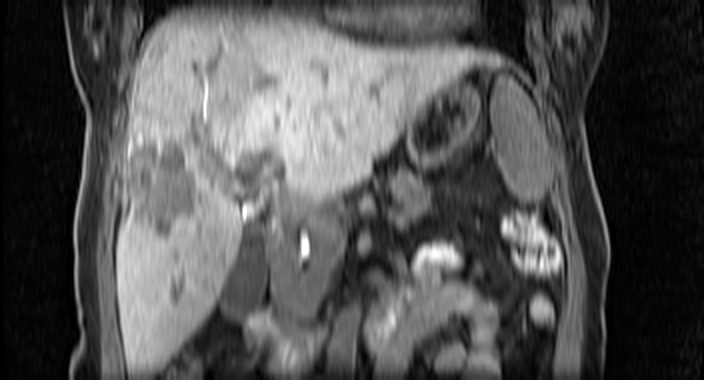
Gd-EOB-DTPA MRI, hepatobiliary phase, before liver resection, coronal reformatted image.
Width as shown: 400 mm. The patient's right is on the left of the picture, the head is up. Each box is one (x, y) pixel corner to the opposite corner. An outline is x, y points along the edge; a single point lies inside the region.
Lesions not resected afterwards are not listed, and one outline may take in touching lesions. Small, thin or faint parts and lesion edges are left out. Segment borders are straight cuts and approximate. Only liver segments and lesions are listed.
{"segment 1": "outline 321,121 335,122 341,135 349,138 347,146 356,148 361,158 371,159 371,172 338,200 309,205 290,193 282,149 291,137 318,127", "segment 2": "outline 327,37 344,37 367,53 490,53 499,61 496,68 481,62 453,78 442,94 427,94 411,125 397,133 392,152 361,157 332,120 336,96", "segment 4": "outline 272,16 294,16 315,32 327,33 325,51 335,96 331,120 321,120 318,126 291,136 281,152 262,151 266,106 272,104 276,83", "segment 5": "outline 126,164 231,164 229,188 243,228 239,257 231,265 215,310 209,312 199,331 189,333 176,353 167,354 167,368 153,379 132,379 128,373 120,325 116,249 126,209 120,193", "segment 8": "outline 181,5 258,5 261,11 269,11 275,83 271,104 265,106 261,138 261,151 269,156 261,157 258,163 126,163 126,122 134,69 146,51 150,27", "hepatic lesion": "outline 131,132 152,132 169,148 187,149 191,178 197,180 205,204 201,220 183,233 176,247 153,242 146,231 132,230 126,178 136,151 130,146; lying in segment 5 with extension into segment 8; 70 mm across on this slice"}